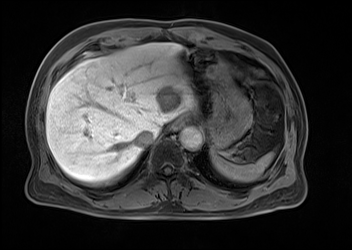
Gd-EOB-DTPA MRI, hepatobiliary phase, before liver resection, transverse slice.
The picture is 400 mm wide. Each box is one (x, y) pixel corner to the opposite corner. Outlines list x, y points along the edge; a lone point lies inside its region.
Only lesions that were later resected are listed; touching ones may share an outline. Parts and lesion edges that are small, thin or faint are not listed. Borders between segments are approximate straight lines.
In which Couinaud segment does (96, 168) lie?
Segment VII (right posterior section, superior).
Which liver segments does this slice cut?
Segments I, II, IV, VII and VIII.
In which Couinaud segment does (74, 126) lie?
Segment VIII (right anterior section, superior).
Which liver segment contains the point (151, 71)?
Segment II (left lateral section, superior).
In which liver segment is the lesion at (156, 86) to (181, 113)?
Segment II.
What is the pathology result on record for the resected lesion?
Intrahepatic cholangiocarcinoma.